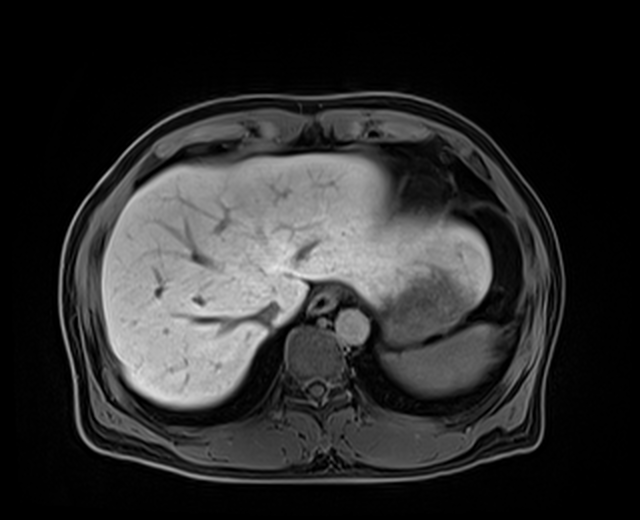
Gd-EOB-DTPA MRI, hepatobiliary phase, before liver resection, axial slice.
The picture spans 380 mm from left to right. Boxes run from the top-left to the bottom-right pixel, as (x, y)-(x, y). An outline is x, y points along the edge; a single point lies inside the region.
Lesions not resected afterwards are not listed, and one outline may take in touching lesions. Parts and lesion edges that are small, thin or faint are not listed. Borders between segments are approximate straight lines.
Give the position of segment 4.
Outline (282, 154) (287, 158) (291, 275) (282, 273) (275, 278) (273, 297) (269, 301) (128, 201) (150, 182) (184, 164) (213, 168) (256, 156).
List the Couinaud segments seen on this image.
Segments 1, 2, 4, 7 and 8.
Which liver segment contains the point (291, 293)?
Segment 1.
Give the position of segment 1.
Outline (282, 274) (287, 274) (294, 278) (303, 278) (307, 282) (309, 289) (301, 307) (287, 321) (276, 327) (274, 320) (280, 315) (280, 304) (274, 293) (274, 288) (276, 287) (274, 282).